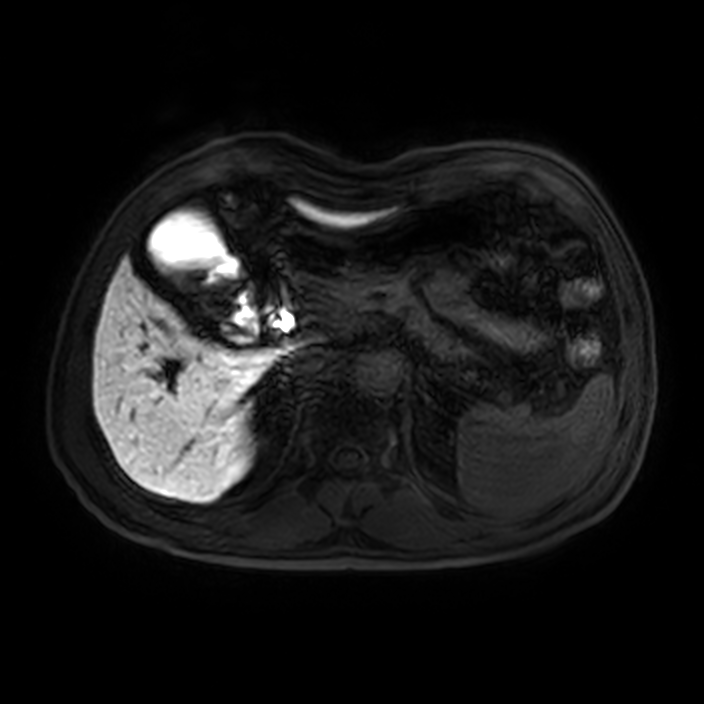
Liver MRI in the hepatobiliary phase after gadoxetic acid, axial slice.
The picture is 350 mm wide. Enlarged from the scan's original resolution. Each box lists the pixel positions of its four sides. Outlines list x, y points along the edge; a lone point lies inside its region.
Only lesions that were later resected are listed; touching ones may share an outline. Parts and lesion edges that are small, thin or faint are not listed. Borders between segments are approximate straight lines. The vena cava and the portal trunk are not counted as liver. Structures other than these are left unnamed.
{"liver": "box left=94, top=260, right=291, bottom=501 and outline (296, 202) (305, 202) (314, 208) (319, 208) (324, 212) (333, 212) (334, 214) (377, 214) (377, 217) (361, 225) (342, 227) (341, 225) (332, 225) (331, 223) (324, 223) (323, 221) (308, 217) (296, 207)", "spleen": "left=456, top=376, right=613, bottom=513"}